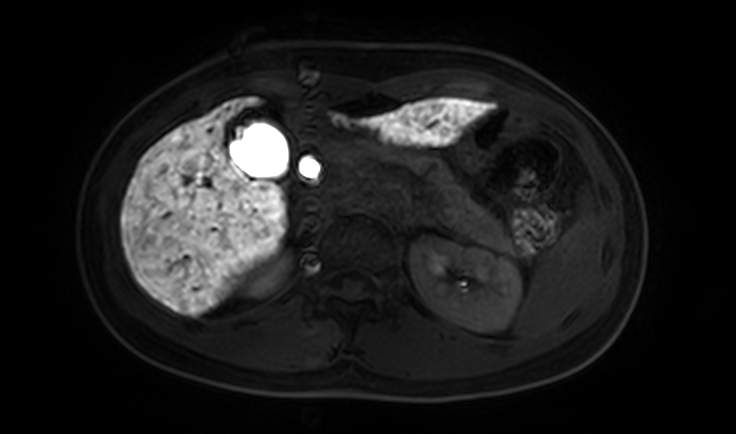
Gd-EOB-DTPA MRI, hepatobiliary phase, before liver resection, transverse slice.
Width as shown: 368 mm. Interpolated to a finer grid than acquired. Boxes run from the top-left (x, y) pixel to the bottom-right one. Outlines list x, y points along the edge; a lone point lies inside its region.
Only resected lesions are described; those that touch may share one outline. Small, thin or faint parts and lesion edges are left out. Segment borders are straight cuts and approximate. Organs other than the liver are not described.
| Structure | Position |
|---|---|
| S3 | (368, 100) to (493, 149) |
| S5 | (118, 106) to (287, 247) |
| S6 | outline 278,222 283,230 279,247 242,273 215,307 191,319 142,289 122,255 122,246 |
This slice passes through no resected lesion.